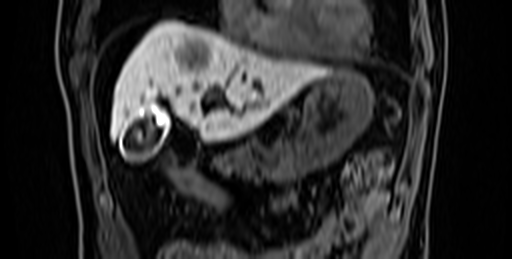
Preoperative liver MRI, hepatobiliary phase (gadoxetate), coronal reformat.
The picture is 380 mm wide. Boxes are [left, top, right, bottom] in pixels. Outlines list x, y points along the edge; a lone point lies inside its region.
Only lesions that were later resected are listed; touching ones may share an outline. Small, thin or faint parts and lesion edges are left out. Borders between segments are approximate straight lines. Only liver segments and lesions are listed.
Segment II (left lateral section, superior) is seen at outline 230,45 237,45 239,49 251,49 253,53 261,53 263,57 279,57 281,61 307,61 309,65 321,65 327,71 324,76 317,76 300,88 223,88 220,82 224,69 228,67. Segment III (left lateral section, inferior) occupies outline 226,89 297,91 283,104 279,104 265,120 249,128 246,133 238,133 236,137 222,137 220,141 205,141 200,132 202,117 211,113 213,109 225,109 230,104. Segment IV (left medial section) lies at outline 175,20 180,24 192,24 194,28 208,28 229,41 227,67 223,69 219,84 207,88 199,98 199,124 182,120 168,98 162,96 170,75. Segment V (right anterior section, inferior) occupies outline 118,81 167,81 167,83 161,96 157,96 149,108 141,108 139,112 135,112 113,137 110,126 112,124 114,90. Segment VIII (right anterior section, superior): outline 163,20 173,21 171,63 167,80 118,80 134,49 146,33. The hepatic lesion lies at outline 183,32 209,33 211,37 211,43 209,45 211,49 211,63 209,65 208,72 178,71 178,65 174,63 174,53 172,49 174,49 176,45 180,45 182,43 184,39 182,35, in segment IV, 37 mm across on this slice, hypointense relative to the liver.